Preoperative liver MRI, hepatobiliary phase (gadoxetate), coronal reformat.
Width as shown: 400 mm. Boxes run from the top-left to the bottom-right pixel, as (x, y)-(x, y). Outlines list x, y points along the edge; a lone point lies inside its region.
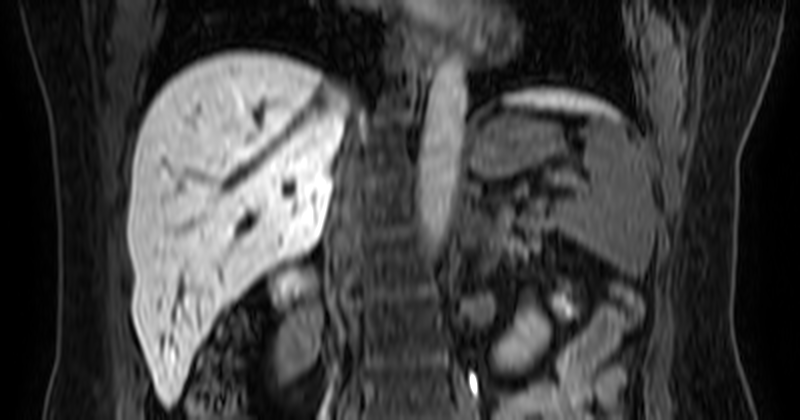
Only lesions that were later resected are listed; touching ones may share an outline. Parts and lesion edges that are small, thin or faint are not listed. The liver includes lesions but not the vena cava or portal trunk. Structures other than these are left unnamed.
{"liver": "box (128, 52)-(341, 403) and outline (527, 88) (568, 88) (571, 92) (592, 96) (595, 100) (616, 108) (619, 122) (615, 123) (610, 115) (599, 115) (596, 111) (555, 111) (552, 107) (531, 107) (528, 103) (508, 102) (508, 97) (513, 92) (524, 92)", "spleen": "(556, 112)-(653, 275)"}
No lesion that was later resected is cut by this slice.